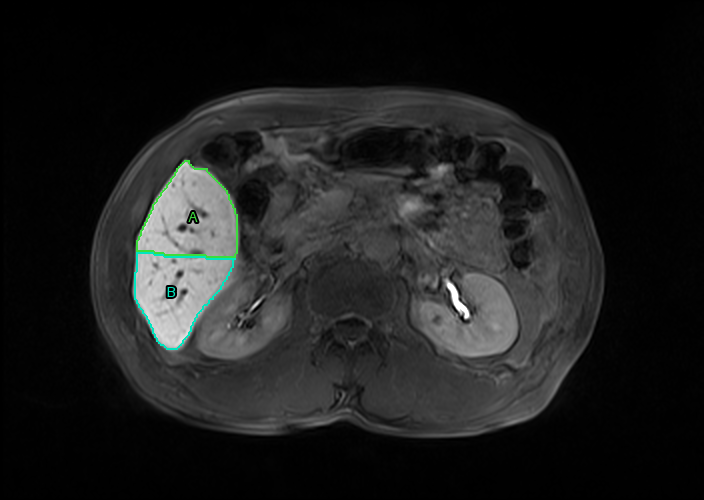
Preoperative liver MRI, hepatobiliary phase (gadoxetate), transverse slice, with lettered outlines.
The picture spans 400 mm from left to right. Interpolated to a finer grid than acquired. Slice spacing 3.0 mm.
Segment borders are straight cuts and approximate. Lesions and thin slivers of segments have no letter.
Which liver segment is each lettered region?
A: Couinaud segment V
B: Couinaud segment VI